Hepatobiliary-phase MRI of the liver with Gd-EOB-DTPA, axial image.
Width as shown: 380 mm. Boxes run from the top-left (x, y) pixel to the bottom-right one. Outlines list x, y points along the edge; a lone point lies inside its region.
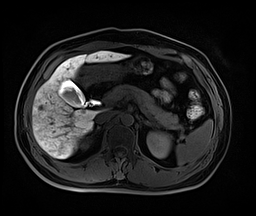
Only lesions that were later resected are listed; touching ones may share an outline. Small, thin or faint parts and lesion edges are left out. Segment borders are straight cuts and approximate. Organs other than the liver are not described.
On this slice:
- Segment III (left lateral section, inferior): outline 98,51 110,51 116,53 125,54 128,55 128,56 117,60 109,60 108,61 87,61 86,60 86,56
- Segment IV (left medial section): outline 79,56 85,56 86,61 84,60 76,68 73,76 62,77 59,79 56,79 52,76 56,69 61,64 70,59
- Segment V (right anterior section, inferior): outline 51,77 57,80 55,90 56,94 69,106 73,111 94,111 96,112 94,116 91,119 85,120 33,124 32,110 35,96 40,87
- Segment VI (right posterior section, inferior): outline 86,120 92,121 91,128 78,138 76,141 76,145 71,153 64,158 54,157 49,154 38,143 34,135 33,125 36,124
- Liver lesion: outline 40,104 41,104 42,105 43,105 43,106 44,107 44,108 43,109 43,110 42,110 41,111 40,111 39,110 38,110 38,109 37,108 37,107 38,106 38,105 39,105; in segment V; measuring 12 mm on this slice; hypointense relative to the liver